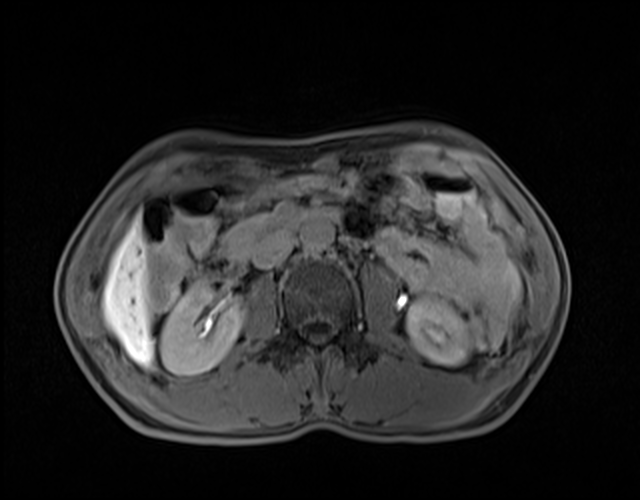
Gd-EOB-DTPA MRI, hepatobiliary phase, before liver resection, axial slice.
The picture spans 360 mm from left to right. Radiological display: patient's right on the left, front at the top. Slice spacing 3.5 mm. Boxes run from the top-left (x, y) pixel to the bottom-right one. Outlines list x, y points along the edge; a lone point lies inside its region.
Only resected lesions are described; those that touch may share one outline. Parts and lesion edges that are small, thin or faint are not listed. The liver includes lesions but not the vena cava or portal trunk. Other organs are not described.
Anatomy and findings:
- Liver: (100, 210) to (155, 369)
- Right paraspinal musculature: (168, 362) to (315, 425)
- Left paraspinal musculature: (328, 360) to (475, 423)